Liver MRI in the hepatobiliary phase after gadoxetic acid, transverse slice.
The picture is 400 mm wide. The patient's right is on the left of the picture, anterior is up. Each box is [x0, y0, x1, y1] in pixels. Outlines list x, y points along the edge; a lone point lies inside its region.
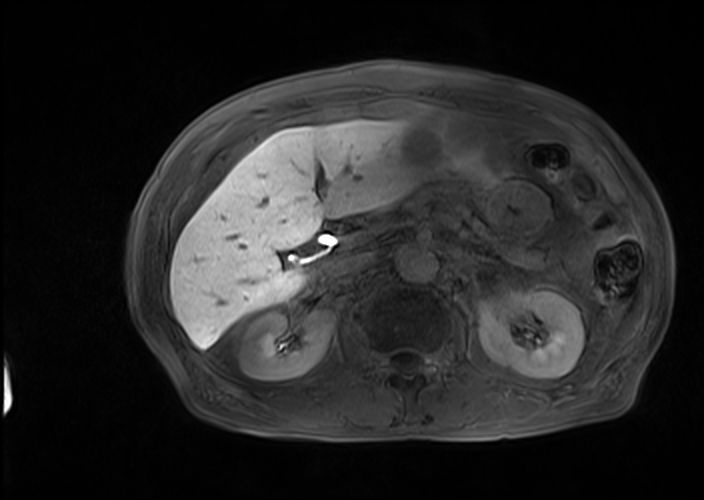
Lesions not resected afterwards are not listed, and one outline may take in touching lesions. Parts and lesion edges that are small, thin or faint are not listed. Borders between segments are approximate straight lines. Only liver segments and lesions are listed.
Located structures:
- S3: outline 442,112 469,116 479,124 487,144 487,163 497,178 491,187 469,181 434,181 383,209 332,217 328,207 328,174 322,165 318,139 320,124 342,118 403,118
- S4: outline 304,126 317,126 321,161 315,170 315,189 329,208 315,235 238,167 248,154 272,136
- S5: outline 236,168 241,168 297,218 313,237 295,247 280,249 277,267 170,267 174,248 184,228
- S6: outline 170,268 313,268 315,277 287,299 246,311 211,345 200,349 188,339 174,313 168,281
- Lesion: outline 452,120 465,120 475,128 475,149 465,157 454,157 449,167 437,175 410,173 398,155 402,128 410,122 427,124; located in S3; measuring 47 mm on this slice; darker than the surrounding parenchyma